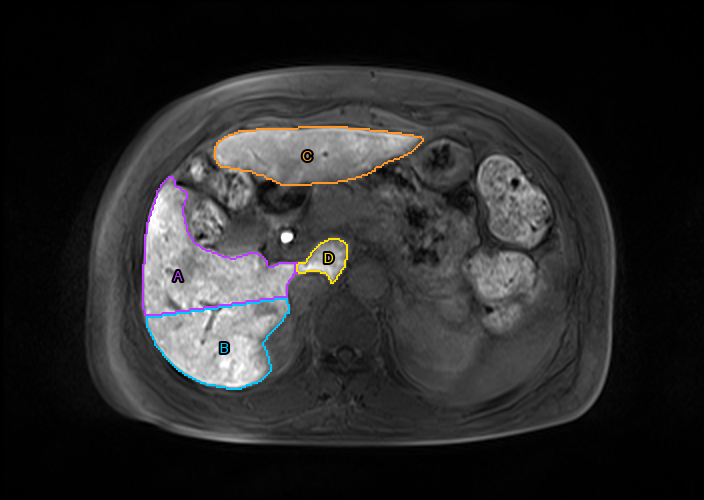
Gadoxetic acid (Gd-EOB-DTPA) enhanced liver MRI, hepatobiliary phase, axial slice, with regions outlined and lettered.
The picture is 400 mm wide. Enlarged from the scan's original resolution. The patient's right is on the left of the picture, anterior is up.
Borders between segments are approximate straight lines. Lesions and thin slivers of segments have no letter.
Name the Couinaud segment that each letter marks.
A: segment V
B: segment VI
C: segment III
D: segment I